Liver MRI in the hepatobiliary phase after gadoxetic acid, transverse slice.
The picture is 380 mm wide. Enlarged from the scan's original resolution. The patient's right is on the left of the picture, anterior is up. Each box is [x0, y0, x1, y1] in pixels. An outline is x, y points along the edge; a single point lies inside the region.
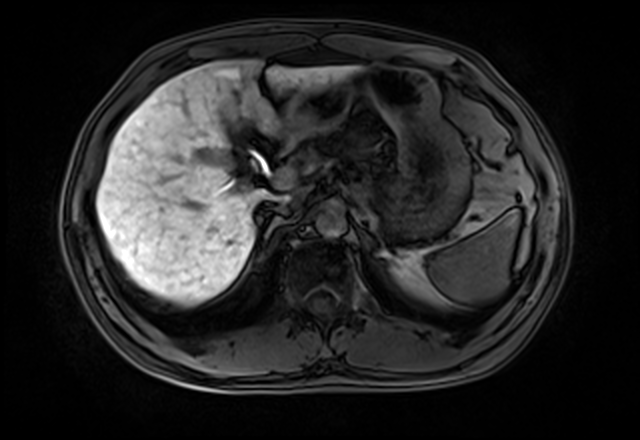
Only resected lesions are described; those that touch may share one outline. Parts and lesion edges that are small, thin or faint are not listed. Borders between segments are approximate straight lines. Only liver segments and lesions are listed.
Segment III lies at [266, 66, 355, 89]. Segment IV occupies outline 242,60 261,62 255,85 271,112 267,123 260,123 247,115 236,115 218,123 186,75 186,72 204,64 235,64. Segment V lies at outline 180,74 195,86 225,138 223,147 200,147 195,157 227,174 230,194 261,192 253,203 194,203 149,187 102,179 122,124 154,90. Segment VI: [96, 180, 253, 303].
This slice passes through no resected lesion.